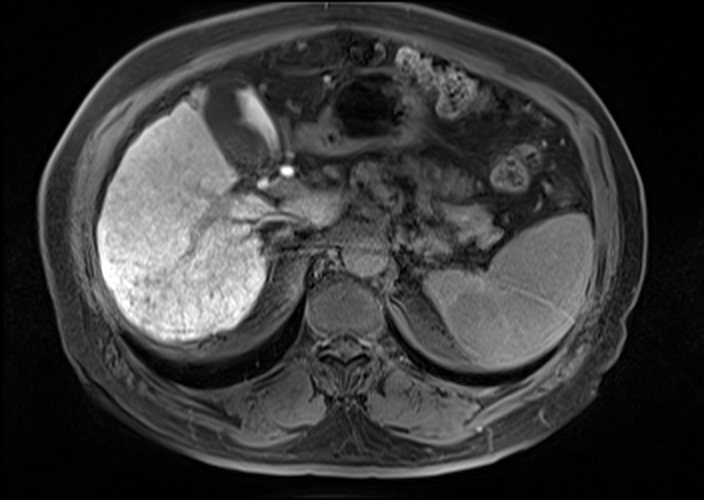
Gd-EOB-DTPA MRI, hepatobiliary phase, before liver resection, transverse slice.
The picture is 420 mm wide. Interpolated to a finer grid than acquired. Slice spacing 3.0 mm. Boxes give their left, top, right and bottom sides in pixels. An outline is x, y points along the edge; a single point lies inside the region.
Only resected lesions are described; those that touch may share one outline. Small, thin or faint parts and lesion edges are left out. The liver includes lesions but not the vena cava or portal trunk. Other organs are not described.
The liver is seen at left=98, top=102, right=273, bottom=343 and left=280, top=190, right=343, bottom=227. Spleen: left=426, top=214, right=589, bottom=363.